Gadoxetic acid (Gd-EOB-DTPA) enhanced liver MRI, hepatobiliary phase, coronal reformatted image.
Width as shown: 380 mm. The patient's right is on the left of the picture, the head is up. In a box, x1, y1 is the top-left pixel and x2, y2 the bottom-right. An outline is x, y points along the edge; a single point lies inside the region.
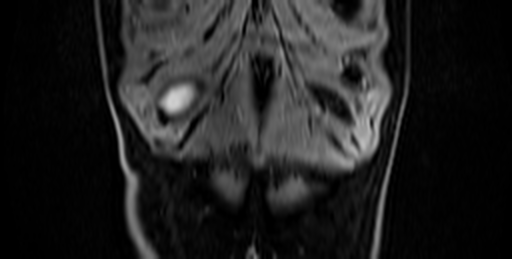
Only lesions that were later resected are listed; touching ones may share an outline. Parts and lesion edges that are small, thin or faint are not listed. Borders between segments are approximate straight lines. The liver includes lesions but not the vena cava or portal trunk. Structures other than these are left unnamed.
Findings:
- Liver: (175, 100)